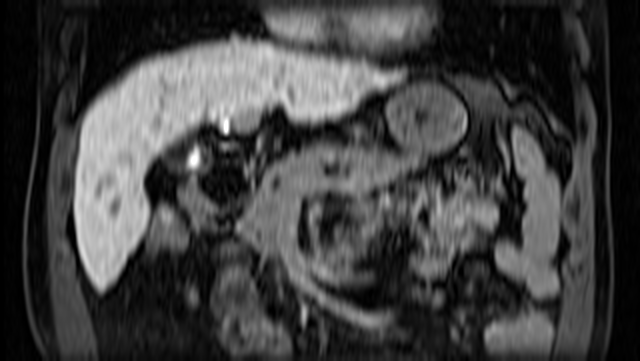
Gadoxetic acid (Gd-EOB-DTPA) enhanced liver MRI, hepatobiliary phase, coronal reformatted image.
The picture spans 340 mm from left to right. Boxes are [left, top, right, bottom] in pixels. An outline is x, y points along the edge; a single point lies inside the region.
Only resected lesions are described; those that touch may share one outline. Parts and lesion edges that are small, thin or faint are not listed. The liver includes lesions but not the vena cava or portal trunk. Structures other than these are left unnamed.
Liver: outline 235,39 270,45 273,51 334,56 363,68 396,68 401,77 396,84 367,89 335,117 290,117 284,106 265,106 226,123 210,118 179,134 145,170 149,212 139,241 115,280 95,287 74,218 88,108 147,56 168,56 185,45 232,45. The spleen lies at [516, 135, 557, 264].
This slice passes through no resected lesion.